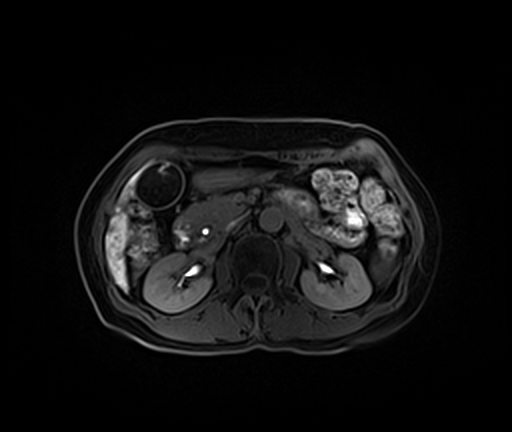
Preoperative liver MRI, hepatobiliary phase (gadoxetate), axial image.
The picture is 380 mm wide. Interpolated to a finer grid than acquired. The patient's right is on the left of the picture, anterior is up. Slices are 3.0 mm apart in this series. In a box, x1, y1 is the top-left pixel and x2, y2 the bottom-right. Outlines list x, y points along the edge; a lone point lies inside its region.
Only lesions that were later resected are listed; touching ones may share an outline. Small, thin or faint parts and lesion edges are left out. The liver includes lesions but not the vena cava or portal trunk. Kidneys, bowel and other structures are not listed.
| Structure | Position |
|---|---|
| liver | x1=106 y1=214 x2=127 y2=289 |
| right paraspinal musculature | x1=156 y1=302 x2=249 y2=343 |
| left paraspinal musculature | x1=264 y1=302 x2=357 y2=339 |
No resected lesion lies on this slice.